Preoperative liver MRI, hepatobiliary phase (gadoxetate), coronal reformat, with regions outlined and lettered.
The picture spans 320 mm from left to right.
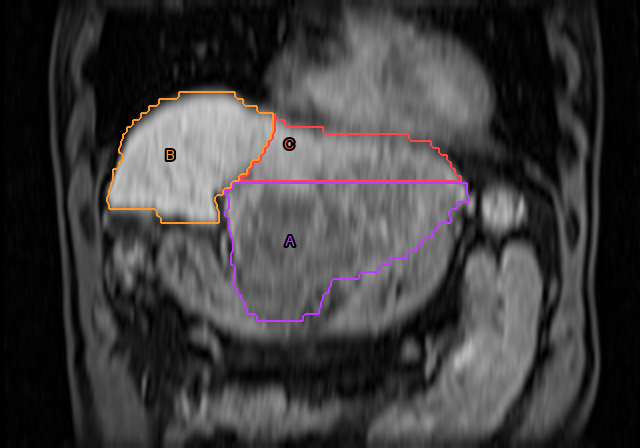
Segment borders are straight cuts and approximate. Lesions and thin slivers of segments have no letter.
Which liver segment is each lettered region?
A: segment III
B: segment IV
C: segment II